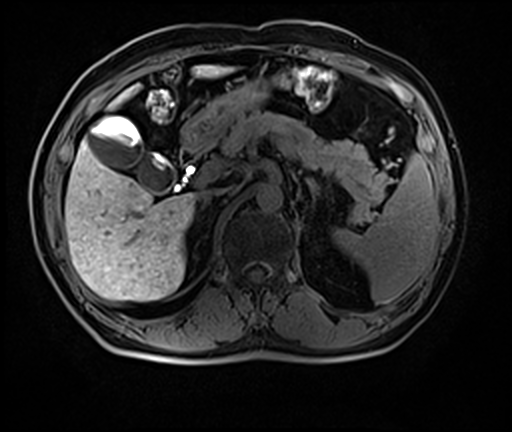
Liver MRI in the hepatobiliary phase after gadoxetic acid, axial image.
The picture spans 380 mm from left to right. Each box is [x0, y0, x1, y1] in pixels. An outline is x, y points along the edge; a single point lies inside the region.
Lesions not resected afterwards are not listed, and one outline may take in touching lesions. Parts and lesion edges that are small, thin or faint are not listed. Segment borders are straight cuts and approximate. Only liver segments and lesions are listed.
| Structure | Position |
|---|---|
| segment III (left lateral section, inferior) | outline 202,64 209,64 210,66 229,66 230,68 233,68 233,71 224,73 223,75 216,75 215,77 202,77 201,75 196,75 194,73 194,68 196,66 201,66 |
| segment V (right anterior section, inferior) | outline 82,142 87,144 100,164 131,178 156,204 174,196 189,196 193,202 191,215 147,225 68,235 66,192 72,166 |
| segment VI (right posterior section, inferior) | outline 188,216 189,221 181,238 183,277 179,285 163,297 147,301 104,297 82,279 72,261 68,236 147,226 |
No lesion that was later resected is cut by this slice.